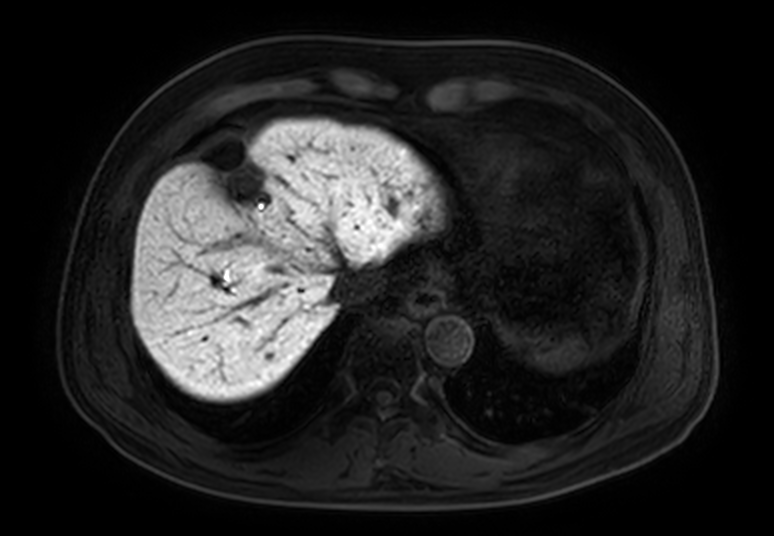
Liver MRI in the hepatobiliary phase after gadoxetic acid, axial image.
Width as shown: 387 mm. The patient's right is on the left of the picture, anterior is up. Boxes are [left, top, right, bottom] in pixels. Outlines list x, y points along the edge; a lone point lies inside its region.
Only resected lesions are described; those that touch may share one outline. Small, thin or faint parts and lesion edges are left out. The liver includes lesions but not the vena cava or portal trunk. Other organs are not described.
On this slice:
- Liver: outline 318,118 367,126 415,152 437,180 441,221 437,229 423,232 421,243 389,261 359,269 344,265 334,273 329,301 335,304 335,313 265,391 227,401 188,391 158,369 134,321 132,272 138,224 148,198 182,162 197,160 218,172 237,172 248,159 252,132 268,122
- Spleen: outline 574,342 583,342 583,351 579,357 575,359 558,359 554,357 556,348 564,344 573,344
- Focal liver lesion: outline 408,182 425,190 427,223 421,229 412,229 401,219 394,219 380,199 382,186 403,186; 29 mm across on this slice